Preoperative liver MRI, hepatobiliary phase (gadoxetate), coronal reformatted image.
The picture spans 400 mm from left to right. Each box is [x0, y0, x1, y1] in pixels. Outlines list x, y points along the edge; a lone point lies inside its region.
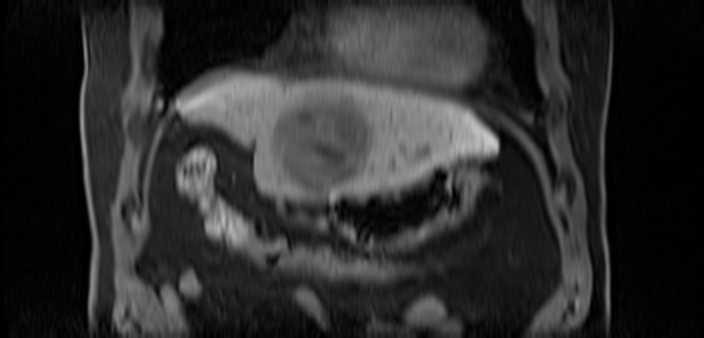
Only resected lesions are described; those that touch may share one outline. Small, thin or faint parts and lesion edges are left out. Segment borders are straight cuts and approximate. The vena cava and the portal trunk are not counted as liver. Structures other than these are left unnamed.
{"liver": "[180, 69, 499, 200]", "hepatic lesion": "[270, 90, 367, 194]; lying in S3, extending into S2; measuring 62 mm on this slice; hypointense to the surrounding liver"}